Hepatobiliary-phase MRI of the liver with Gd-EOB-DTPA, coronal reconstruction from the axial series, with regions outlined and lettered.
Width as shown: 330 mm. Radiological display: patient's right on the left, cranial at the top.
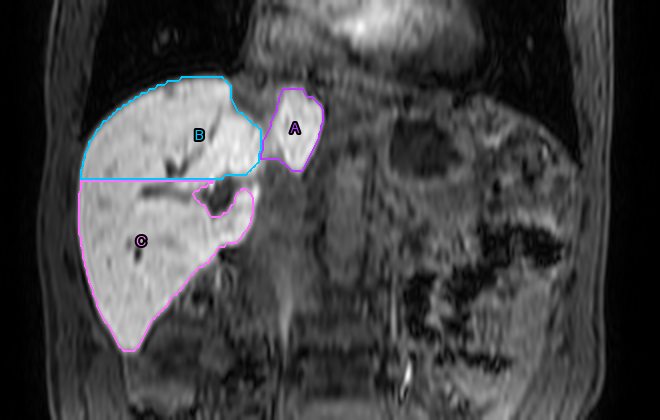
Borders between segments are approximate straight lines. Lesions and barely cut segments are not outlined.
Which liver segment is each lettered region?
A: segment I
B: segment VIII
C: segment V